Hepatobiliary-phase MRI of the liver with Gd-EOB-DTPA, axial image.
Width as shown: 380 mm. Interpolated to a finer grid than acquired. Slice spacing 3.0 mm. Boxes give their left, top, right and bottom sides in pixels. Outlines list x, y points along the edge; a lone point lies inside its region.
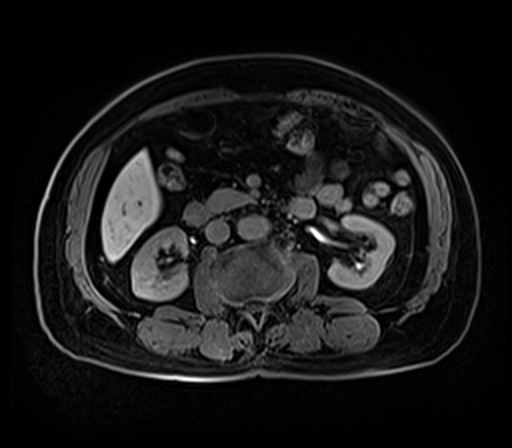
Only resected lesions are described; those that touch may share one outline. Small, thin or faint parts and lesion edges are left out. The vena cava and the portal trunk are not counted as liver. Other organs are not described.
The liver occupies left=102, top=152, right=159, bottom=261. The right paraspinal musculature is seen at left=134, top=318, right=253, bottom=359. The left paraspinal musculature occupies left=266, top=308, right=379, bottom=355.
This slice passes through no resected lesion.